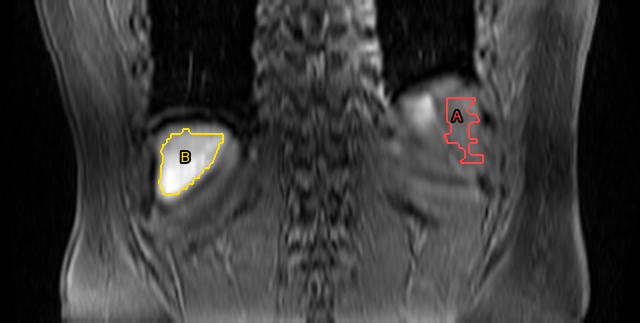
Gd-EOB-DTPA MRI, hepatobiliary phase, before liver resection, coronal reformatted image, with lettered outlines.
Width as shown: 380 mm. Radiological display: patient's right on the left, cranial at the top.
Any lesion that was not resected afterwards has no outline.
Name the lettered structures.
A: spleen
B: liver